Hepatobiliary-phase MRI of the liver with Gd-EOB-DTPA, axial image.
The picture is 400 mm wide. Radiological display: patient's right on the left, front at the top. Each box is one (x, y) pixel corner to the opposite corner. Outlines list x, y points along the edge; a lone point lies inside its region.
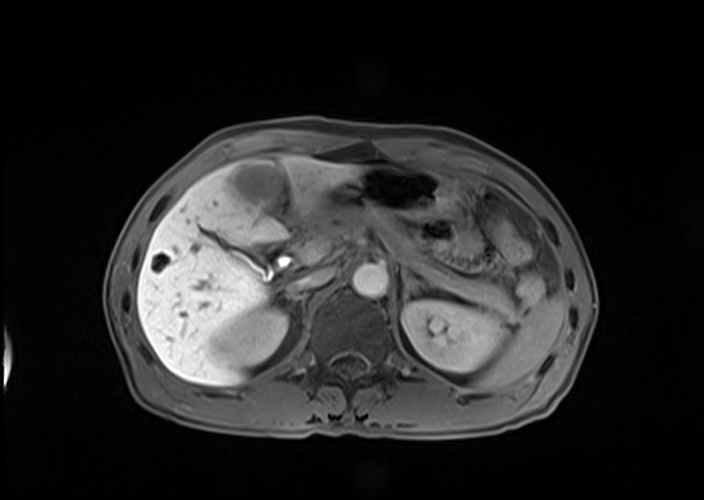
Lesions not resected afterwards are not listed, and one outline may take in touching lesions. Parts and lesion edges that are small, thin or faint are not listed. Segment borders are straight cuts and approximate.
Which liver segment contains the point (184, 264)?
Couinaud segment V.
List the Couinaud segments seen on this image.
Couinaud segments III, IV, V and VI.
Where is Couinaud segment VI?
Outline 258,292 269,292 265,301 240,313 217,340 217,351 239,374 239,385 208,385 178,377 162,363 140,323 142,310.
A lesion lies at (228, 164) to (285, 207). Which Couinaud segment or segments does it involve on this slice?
Couinaud segment IV.
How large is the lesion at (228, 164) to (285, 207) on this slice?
About 33 mm.